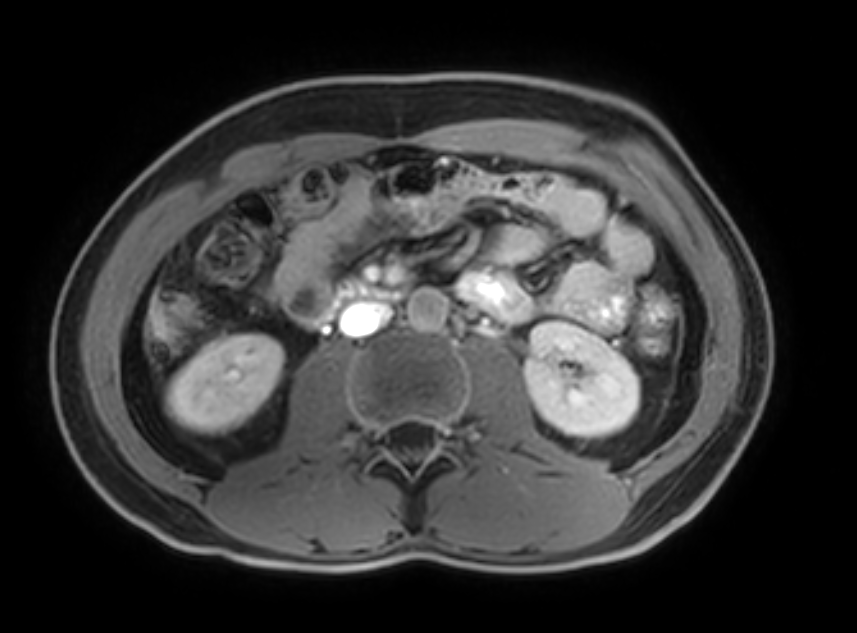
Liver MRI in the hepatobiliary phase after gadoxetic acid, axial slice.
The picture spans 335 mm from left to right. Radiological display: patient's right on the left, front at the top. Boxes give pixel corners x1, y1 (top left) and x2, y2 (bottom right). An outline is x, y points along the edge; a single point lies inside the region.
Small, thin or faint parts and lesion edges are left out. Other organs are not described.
{"right paraspinal muscle group (erector spinae)": "outline 336,449 347,455 338,471 352,464 355,474 391,486 398,496 397,525 380,543 326,549 313,537 309,549 285,547 231,527 211,509 211,491 227,481 297,477", "left paraspinal muscle group (erector spinae)": "outline 476,446 490,448 538,477 615,473 627,497 627,511 601,537 571,547 542,549 531,541 489,550 443,542 427,520 428,486 474,468"}